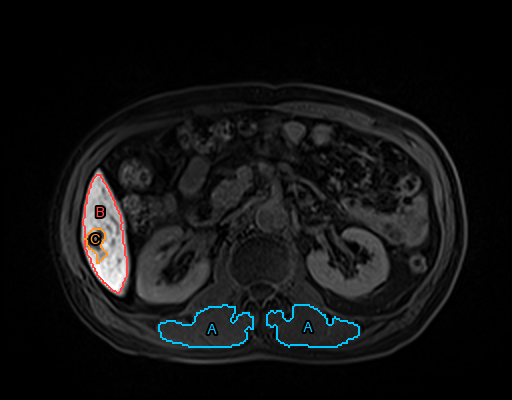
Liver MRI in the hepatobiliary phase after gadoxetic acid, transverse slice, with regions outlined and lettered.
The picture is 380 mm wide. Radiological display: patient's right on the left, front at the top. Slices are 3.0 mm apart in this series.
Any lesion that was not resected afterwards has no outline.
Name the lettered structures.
A: back muscle group (paraspinal)
B: liver
C: lesion (later resected)